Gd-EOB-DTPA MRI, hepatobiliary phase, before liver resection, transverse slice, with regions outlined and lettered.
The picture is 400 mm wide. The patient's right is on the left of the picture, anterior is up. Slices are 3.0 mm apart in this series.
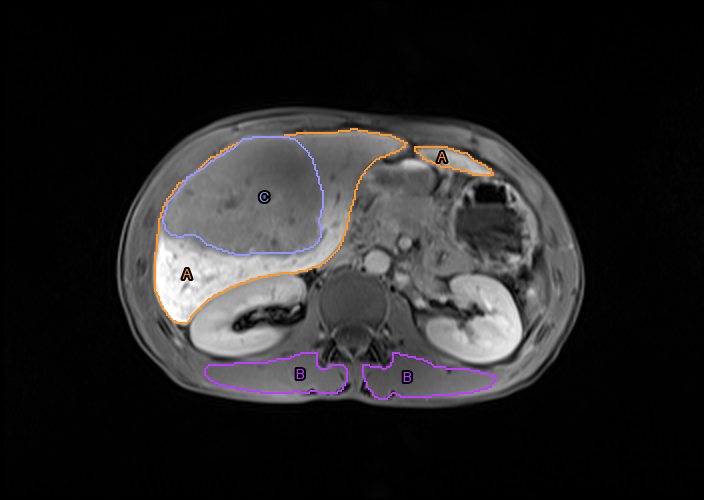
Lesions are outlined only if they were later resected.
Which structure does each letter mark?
A: liver
B: paraspinal muscle group (erector spinae)
C: hepatic lesion (later resected)